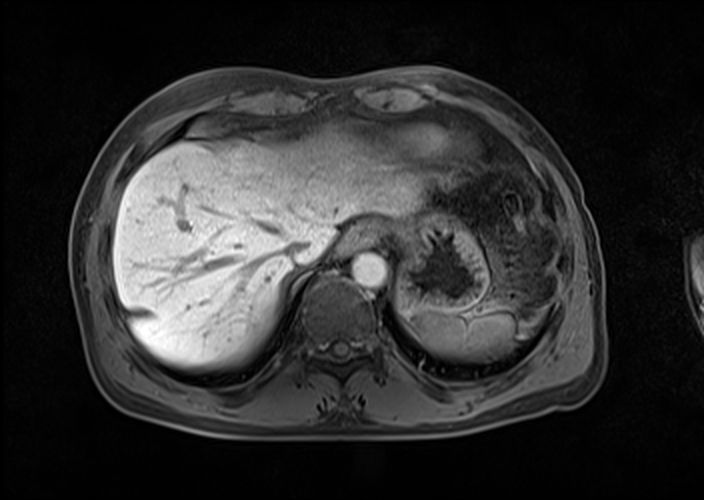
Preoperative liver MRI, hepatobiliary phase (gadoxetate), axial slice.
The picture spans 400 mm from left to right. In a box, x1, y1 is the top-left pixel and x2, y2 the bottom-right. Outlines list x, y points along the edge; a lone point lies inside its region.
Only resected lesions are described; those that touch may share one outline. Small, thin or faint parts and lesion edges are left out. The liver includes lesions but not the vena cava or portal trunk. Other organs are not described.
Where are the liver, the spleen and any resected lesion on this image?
The liver lies at x1=112 y1=136 x2=427 y2=369. The spleen occupies x1=418 y1=314 x2=511 y2=349.
No lesion that was later resected is cut by this slice.